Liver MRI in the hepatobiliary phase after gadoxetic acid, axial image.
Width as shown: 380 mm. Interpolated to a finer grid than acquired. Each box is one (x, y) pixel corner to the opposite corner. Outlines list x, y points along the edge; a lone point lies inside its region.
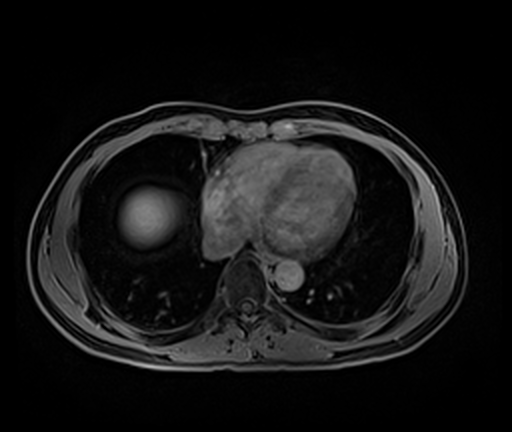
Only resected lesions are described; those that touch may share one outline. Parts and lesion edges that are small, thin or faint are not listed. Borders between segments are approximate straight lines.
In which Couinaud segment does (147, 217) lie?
Segment VIII.
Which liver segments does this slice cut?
Segment VIII.
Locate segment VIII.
(126, 194) to (171, 239).